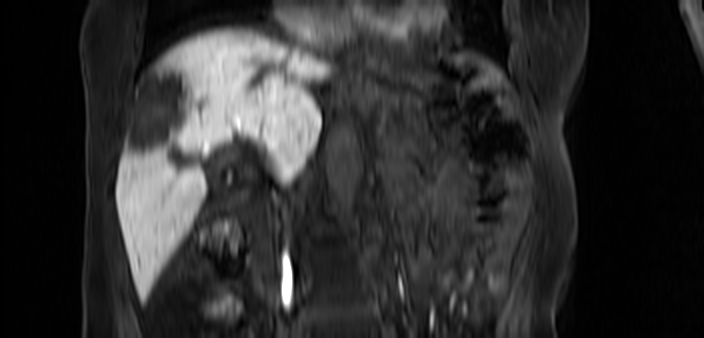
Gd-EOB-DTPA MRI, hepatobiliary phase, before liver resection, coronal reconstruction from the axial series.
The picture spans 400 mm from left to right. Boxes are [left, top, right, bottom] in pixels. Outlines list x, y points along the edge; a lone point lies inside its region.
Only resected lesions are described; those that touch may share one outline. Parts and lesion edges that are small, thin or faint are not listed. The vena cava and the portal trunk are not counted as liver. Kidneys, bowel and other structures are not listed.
The liver occupies outline 211,26 258,32 275,48 283,69 289,58 329,64 324,78 283,80 311,91 321,112 317,146 288,184 278,183 266,149 250,136 235,136 199,152 203,199 193,225 141,305 116,204 124,107 132,104 145,69 181,37 208,32. The lesion is seen at outline 147,69 178,69 183,75 187,85 187,98 181,112 183,125 175,126 171,133 176,147 149,147 146,152 131,152 124,141 130,125 126,117 136,109 138,85, longest diameter 54 mm here, darker than the surrounding parenchyma.